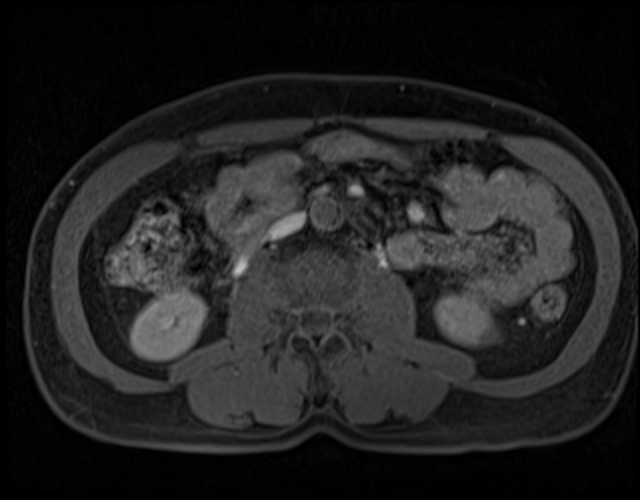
Liver MRI in the hepatobiliary phase after gadoxetic acid, axial image.
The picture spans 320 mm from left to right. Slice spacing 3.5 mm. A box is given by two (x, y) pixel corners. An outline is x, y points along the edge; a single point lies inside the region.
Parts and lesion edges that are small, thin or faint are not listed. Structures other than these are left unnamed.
Right paraspinal muscle group (erector spinae): (190, 354)-(309, 423). The left paraspinal muscle group (erector spinae) occupies (330, 352)-(445, 421).